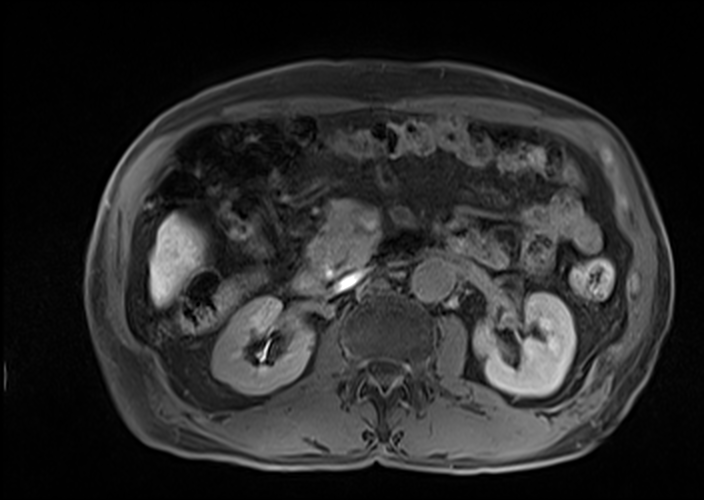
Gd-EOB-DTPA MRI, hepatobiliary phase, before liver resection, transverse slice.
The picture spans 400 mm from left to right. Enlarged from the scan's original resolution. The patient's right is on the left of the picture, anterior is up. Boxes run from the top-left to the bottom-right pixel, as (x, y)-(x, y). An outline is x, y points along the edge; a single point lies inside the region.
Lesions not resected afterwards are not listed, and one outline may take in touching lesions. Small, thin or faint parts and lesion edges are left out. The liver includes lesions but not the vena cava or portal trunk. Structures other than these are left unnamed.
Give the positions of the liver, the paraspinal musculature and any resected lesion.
The liver occupies outline (174, 212) (179, 212) (199, 234) (201, 251) (195, 265) (179, 278) (169, 297) (156, 301) (152, 295) (152, 258) (158, 230). Right paraspinal musculature: outline (322, 392) (335, 392) (348, 402) (359, 398) (371, 406) (373, 419) (361, 434) (363, 445) (359, 449) (343, 455) (319, 445) (313, 446) (315, 453) (252, 449) (224, 435) (224, 422) (234, 416) (289, 406). The left paraspinal musculature lies at outline (432, 398) (443, 398) (450, 404) (474, 410) (527, 410) (532, 414) (543, 414) (549, 427) (537, 443) (513, 451) (453, 457) (445, 453) (402, 453) (396, 447) (398, 438) (390, 433) (390, 412) (400, 404) (417, 410).
No lesion that was later resected is cut by this slice.